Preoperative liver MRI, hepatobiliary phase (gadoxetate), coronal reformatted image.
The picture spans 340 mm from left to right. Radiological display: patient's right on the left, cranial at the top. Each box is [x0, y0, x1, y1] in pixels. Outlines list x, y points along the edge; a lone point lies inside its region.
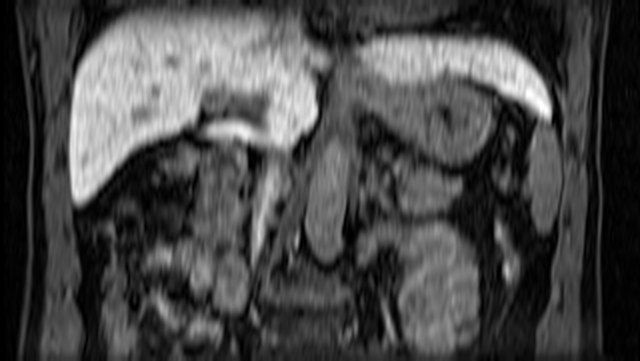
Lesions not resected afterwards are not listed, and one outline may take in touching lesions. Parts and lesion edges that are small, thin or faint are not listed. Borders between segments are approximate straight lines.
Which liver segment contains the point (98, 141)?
Couinaud segment V.
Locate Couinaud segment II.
Outline 393,34 496,39 529,63 545,94 509,95 488,78 471,78 468,72 441,72 438,78 421,78 418,84 393,84 369,67 362,54 373,39 391,39.
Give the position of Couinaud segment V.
Outline 72,113 207,113 209,124 236,118 247,128 232,140 209,140 204,123 186,134 159,134 144,146 133,146 96,191 84,202 75,202 70,184.
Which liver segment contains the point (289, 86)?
Couinaud segment I.
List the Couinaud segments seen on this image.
Couinaud segments I, II, V and VIII.